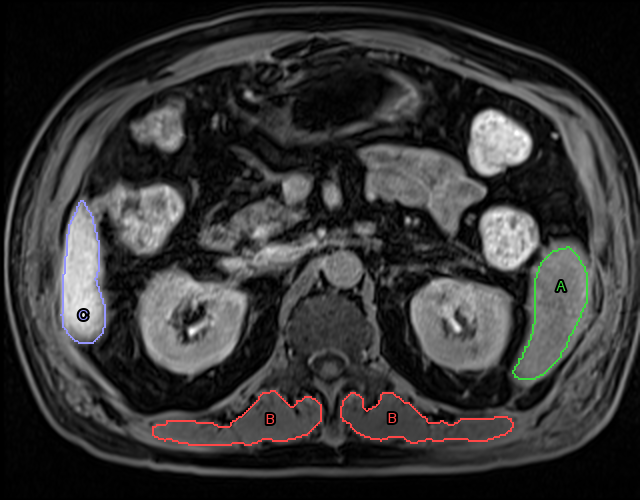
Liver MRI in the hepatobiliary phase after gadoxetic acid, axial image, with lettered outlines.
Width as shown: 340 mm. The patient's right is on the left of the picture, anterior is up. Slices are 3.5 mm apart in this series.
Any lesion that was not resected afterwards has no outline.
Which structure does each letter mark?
A: spleen
B: paraspinal muscle group
C: liver